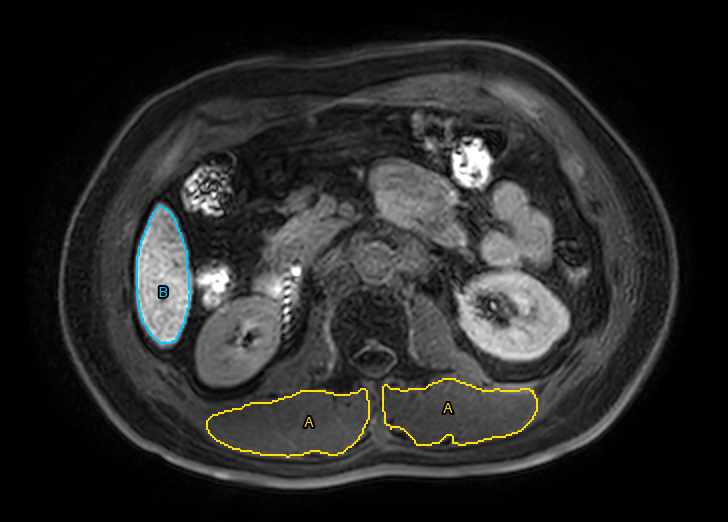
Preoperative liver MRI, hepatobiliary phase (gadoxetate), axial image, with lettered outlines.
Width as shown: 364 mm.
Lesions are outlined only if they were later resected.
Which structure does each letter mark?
A: paraspinal muscle group (erector spinae)
B: liver